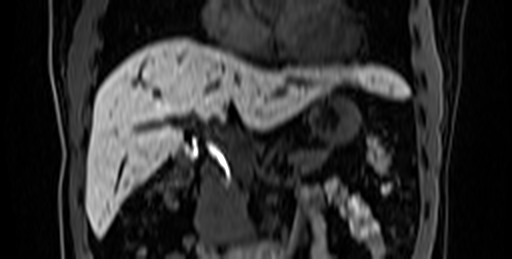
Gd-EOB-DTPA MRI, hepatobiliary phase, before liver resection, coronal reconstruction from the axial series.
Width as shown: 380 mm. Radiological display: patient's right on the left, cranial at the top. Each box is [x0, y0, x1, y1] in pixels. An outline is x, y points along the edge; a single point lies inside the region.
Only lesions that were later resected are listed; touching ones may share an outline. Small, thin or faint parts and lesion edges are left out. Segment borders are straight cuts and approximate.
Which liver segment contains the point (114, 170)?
Segment V (right anterior section, inferior).
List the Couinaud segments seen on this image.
Segments II, III, IV, V and VIII.
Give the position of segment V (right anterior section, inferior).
Outline 90,146 179,146 178,149 170,149 167,160 121,199 121,205 113,211 113,217 102,238 94,237 92,223 88,221 90,215 84,209 88,189 86,179 90,172.